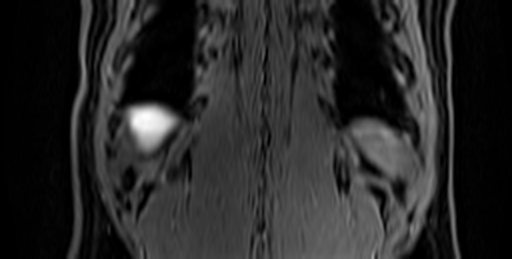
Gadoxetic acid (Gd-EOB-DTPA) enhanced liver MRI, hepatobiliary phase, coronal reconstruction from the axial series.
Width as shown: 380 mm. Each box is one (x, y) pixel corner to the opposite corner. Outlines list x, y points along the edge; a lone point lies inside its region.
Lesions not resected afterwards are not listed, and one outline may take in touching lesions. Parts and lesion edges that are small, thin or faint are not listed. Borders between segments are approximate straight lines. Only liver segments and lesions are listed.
Segment VI lies at outline 134,121 164,121 165,128 154,141 143,141 134,128. Segment VII: outline 137,109 158,109 167,120 134,120.
This slice passes through no resected lesion.